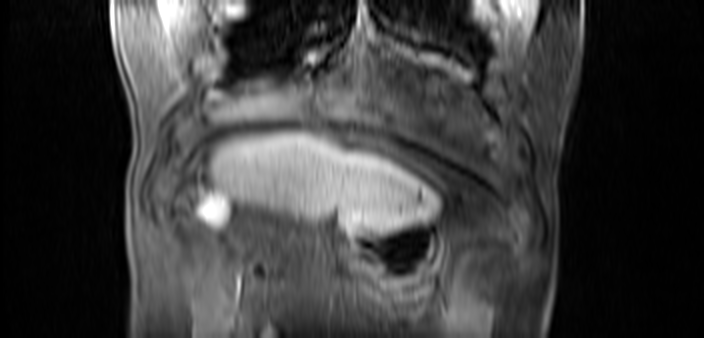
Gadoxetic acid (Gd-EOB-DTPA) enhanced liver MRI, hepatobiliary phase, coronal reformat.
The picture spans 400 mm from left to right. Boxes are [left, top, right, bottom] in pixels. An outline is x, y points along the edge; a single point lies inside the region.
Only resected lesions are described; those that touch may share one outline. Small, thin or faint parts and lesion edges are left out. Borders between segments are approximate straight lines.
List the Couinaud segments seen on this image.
Segments II, III, IV, V and VIII.
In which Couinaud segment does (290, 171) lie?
Segment IV.
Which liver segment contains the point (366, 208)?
Segment III.
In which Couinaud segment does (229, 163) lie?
Segment VIII.